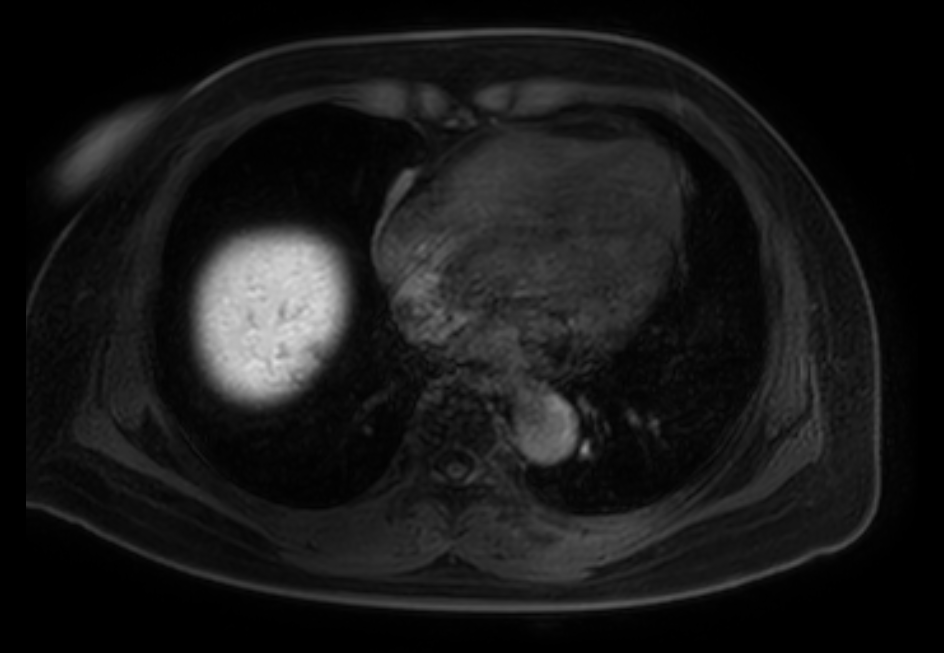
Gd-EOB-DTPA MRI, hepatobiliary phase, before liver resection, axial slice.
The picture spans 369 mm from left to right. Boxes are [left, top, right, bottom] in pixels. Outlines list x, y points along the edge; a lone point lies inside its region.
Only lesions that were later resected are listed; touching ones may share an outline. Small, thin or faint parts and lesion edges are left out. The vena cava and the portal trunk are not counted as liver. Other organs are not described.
{"liver": "[199, 236, 339, 390]"}
No resected lesion lies on this slice.